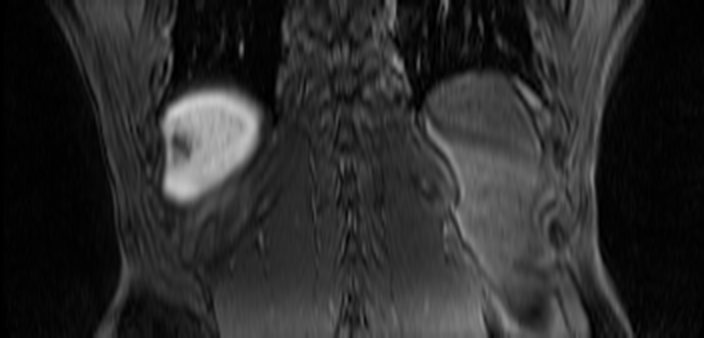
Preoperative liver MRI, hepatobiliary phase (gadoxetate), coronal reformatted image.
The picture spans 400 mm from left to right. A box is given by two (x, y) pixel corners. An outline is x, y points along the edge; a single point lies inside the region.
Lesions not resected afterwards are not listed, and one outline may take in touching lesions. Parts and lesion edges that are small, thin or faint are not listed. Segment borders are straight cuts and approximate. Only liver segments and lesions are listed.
Couinaud segment VI: outline (163, 132) (257, 132) (257, 146) (249, 157) (235, 165) (232, 173) (225, 173) (214, 189) (205, 189) (194, 200) (177, 200) (164, 188) (168, 149). Couinaud segment VII lies at outline (203, 90) (232, 90) (243, 100) (252, 100) (259, 112) (255, 117) (259, 130) (164, 131) (168, 107) (183, 95) (200, 95). The liver lesion lies at outline (179, 127) (182, 127) (187, 135) (193, 138) (195, 143) (195, 146) (191, 149) (189, 157) (178, 157) (178, 154) (172, 151) (172, 143) (170, 138) (174, 135), located in Couinaud segment VI, 18 mm across on this slice, hypointense relative to the liver.